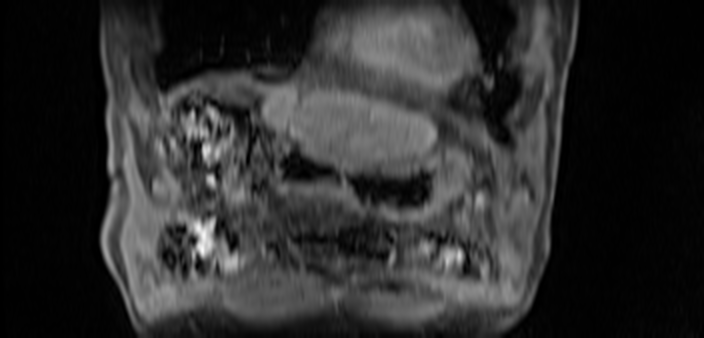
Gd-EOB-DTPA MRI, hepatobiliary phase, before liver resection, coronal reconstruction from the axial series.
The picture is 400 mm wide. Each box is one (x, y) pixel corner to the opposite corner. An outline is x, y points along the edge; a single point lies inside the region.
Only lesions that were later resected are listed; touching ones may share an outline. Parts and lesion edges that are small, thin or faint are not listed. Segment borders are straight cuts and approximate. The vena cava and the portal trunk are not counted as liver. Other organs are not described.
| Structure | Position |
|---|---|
| liver | (264, 90) to (435, 157) |
No lesion that was later resected is cut by this slice.